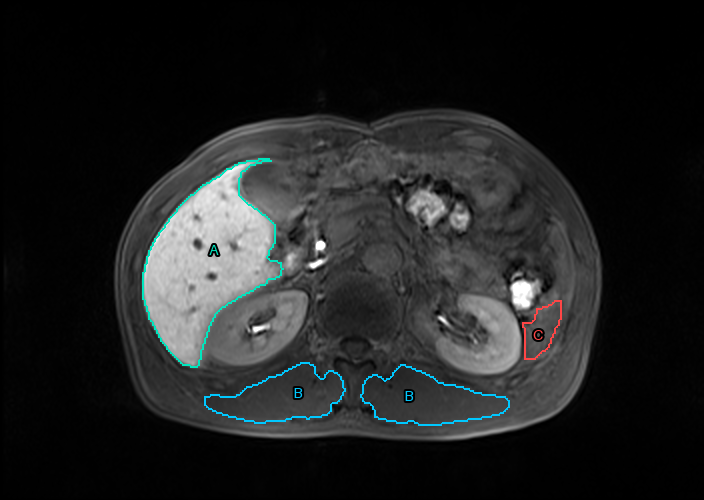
Gadoxetic acid (Gd-EOB-DTPA) enhanced liver MRI, hepatobiliary phase, axial image, with lettered outlines.
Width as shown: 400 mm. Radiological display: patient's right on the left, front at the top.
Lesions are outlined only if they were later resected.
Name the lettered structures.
A: liver
B: paraspinal musculature
C: spleen